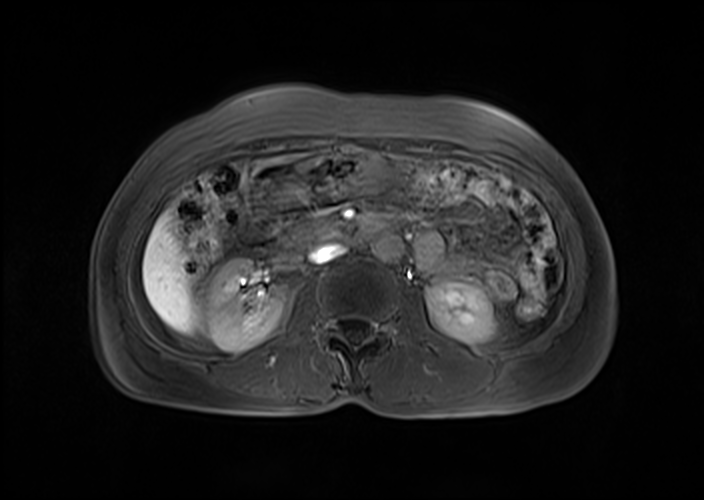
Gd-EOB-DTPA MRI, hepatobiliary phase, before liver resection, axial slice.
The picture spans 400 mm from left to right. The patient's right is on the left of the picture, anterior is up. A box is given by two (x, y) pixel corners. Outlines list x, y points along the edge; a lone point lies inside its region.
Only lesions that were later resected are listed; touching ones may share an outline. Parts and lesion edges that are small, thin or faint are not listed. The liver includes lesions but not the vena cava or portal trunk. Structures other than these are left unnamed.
Liver: (144, 212)-(191, 329). The right paraspinal musculature lies at (303, 370). Left paraspinal musculature: (406, 373).
No resected lesion lies on this slice.